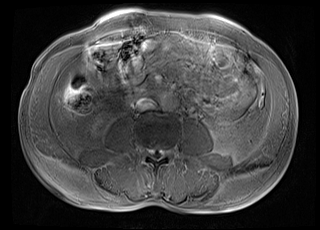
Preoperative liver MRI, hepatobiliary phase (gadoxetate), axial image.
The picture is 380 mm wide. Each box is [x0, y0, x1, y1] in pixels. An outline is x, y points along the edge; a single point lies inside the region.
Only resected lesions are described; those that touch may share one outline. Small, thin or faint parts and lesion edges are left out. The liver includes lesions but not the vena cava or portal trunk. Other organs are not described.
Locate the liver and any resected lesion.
The liver occupies outline 77,73 79,73 84,79 84,89 82,91 78,91 73,95 67,97 65,95 65,92 69,87 70,82 73,79 74,76.
This slice passes through no resected lesion.